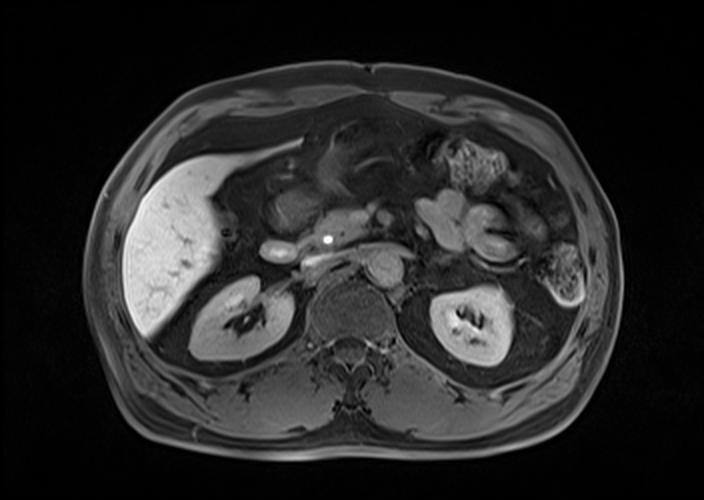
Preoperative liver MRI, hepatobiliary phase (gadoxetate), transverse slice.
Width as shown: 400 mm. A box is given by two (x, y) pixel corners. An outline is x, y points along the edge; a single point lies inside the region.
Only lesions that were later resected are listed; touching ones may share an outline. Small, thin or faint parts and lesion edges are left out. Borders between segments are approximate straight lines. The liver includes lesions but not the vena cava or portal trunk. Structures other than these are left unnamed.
{"liver": "outline (298, 138) (303, 139) (295, 149) (262, 157) (228, 173) (219, 182) (209, 196) (215, 218) (213, 257) (207, 266) (209, 273) (149, 337) (142, 337) (136, 331) (124, 297) (122, 258) (128, 230) (154, 182) (190, 158) (203, 158) (208, 154) (255, 154)", "right paraspinal muscle group": "outline (288, 366) (307, 368) (314, 382) (330, 376) (339, 382) (341, 395) (333, 400) (331, 413) (323, 423) (313, 427) (292, 427) (279, 433) (254, 433) (232, 427) (208, 405) (208, 398) (224, 392) (235, 392) (247, 398) (252, 386)", "left paraspinal muscle group": "outline (394, 368) (405, 368) (425, 376) (430, 382) (453, 392) (460, 402) (470, 398) (495, 400) (501, 411) (477, 427) (453, 433) (418, 433) (409, 427) (386, 427) (372, 417) (360, 390) (368, 380) (385, 388)"}